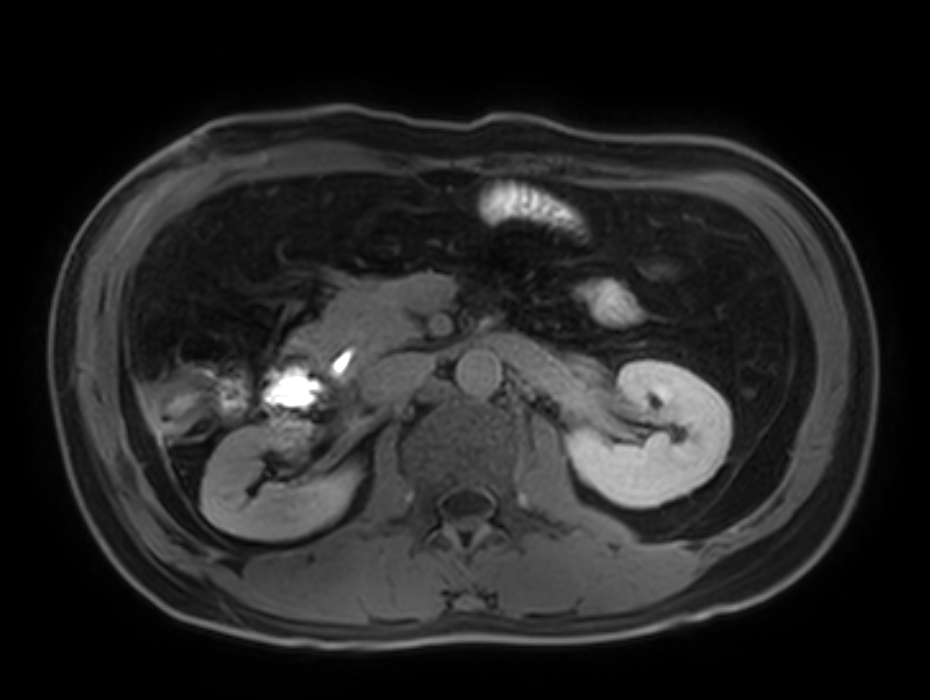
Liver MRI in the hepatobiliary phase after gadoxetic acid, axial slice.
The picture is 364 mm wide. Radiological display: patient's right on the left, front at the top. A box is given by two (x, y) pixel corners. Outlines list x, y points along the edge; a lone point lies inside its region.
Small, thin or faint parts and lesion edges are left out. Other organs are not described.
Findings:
- Right paraspinal muscle group: (244, 524)-(463, 618)
- Left paraspinal muscle group: (474, 531)-(695, 614)